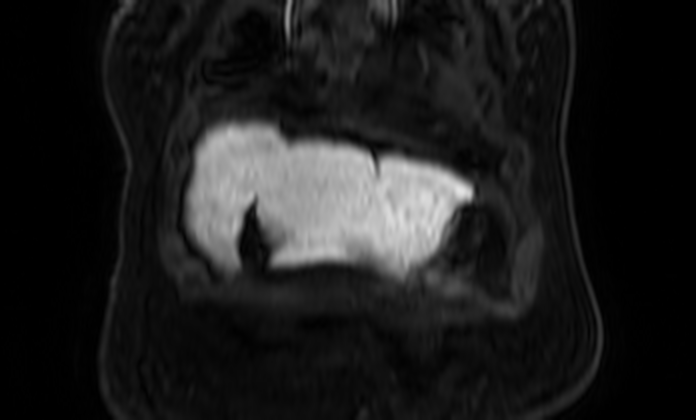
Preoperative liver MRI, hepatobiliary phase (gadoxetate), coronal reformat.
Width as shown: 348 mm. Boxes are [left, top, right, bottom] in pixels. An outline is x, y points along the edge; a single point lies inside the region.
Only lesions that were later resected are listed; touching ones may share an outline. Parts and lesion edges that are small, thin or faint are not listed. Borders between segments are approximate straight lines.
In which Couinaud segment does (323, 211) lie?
Segment III (left lateral section, inferior).
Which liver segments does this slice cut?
Segments II, III and IV.